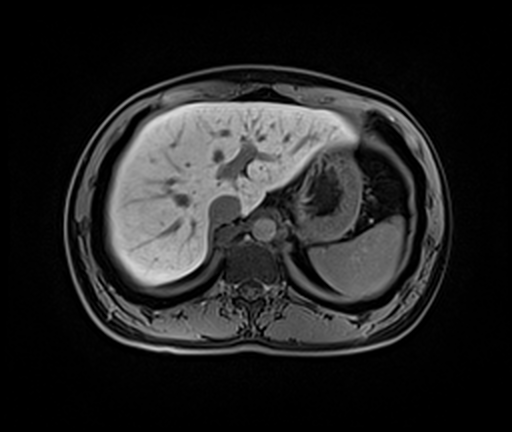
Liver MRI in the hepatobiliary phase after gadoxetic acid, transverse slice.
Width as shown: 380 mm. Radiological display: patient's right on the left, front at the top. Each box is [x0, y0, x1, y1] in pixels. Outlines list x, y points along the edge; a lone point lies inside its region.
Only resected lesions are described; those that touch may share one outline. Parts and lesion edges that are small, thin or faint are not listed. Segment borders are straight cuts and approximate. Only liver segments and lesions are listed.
Segment 1 lies at (249, 193). Segment 3 lies at (285, 136). Segment 4 lies at (225, 127). Segment 7 lies at (158, 239). Segment 8 is seen at (167, 158).
This slice passes through no resected lesion.